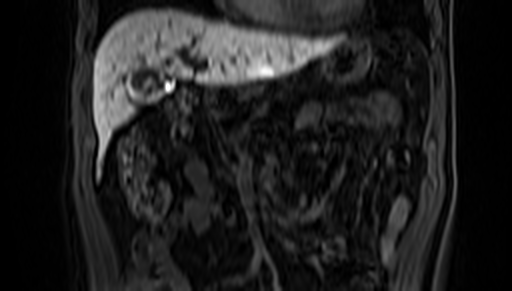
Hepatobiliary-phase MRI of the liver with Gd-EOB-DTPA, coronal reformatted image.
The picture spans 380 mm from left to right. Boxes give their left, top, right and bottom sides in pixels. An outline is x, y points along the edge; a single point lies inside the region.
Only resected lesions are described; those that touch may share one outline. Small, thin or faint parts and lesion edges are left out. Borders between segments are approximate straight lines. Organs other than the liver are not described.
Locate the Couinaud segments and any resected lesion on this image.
Segment II lies at (224, 40). Segment III lies at (223, 70). Segment IV lies at (164, 37). Segment V lies at (111, 106). Segment VIII lies at (115, 56).
No lesion that was later resected is cut by this slice.